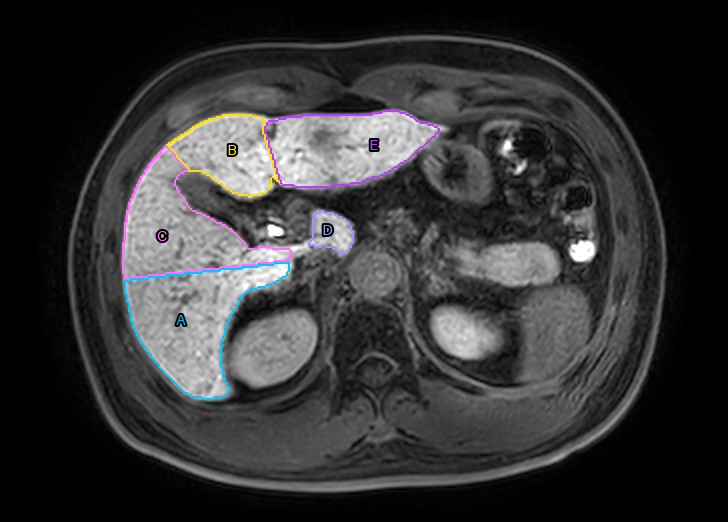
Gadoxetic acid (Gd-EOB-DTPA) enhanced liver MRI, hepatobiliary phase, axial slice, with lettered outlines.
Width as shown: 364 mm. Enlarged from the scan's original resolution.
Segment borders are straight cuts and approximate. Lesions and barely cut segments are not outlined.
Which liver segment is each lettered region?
A: segment VI
B: segment IV
C: segment V
D: segment I
E: segment III